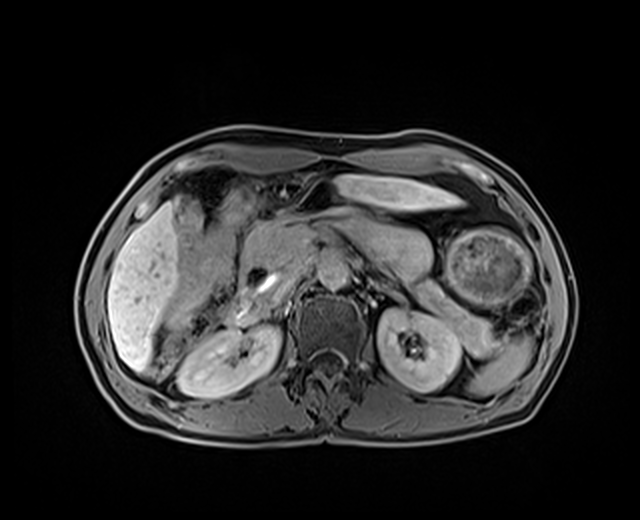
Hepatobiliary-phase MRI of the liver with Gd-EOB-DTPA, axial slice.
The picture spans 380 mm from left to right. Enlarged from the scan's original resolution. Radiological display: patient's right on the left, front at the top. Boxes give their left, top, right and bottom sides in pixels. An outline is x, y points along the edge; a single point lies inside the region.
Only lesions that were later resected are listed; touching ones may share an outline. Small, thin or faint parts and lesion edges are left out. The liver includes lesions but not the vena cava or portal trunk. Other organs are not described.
The liver lies at outline (166, 200) (171, 202) (171, 227) (179, 246) (179, 279) (173, 301) (155, 330) (153, 355) (143, 371) (136, 373) (118, 355) (112, 339) (106, 292) (118, 250) and outline (338, 174) (379, 174) (411, 178) (457, 194) (467, 202) (467, 207) (431, 211) (394, 211) (385, 207) (354, 203) (338, 195) (338, 188) (330, 183). The spleen lies at outline (522, 340) (531, 342) (533, 351) (525, 367) (511, 378) (509, 385) (491, 393) (472, 393) (472, 382) (477, 380) (492, 362) (497, 362) (502, 354) (507, 354) (512, 346). The right paraspinal muscle group (erector spinae) occupies outline (276, 386) (283, 388) (294, 404) (299, 404) (308, 390) (321, 396) (319, 409) (309, 416) (313, 420) (311, 429) (280, 427) (277, 431) (240, 433) (233, 427) (214, 427) (186, 417) (188, 408) (205, 410) (251, 402). The left paraspinal muscle group (erector spinae) is seen at outline (372, 386) (389, 390) (416, 406) (461, 406) (473, 414) (473, 419) (451, 429) (382, 433) (348, 427) (342, 423) (343, 413) (330, 413) (328, 402) (336, 394) (347, 392) (353, 398) (351, 403) (361, 406) (366, 390).
No lesion that was later resected is cut by this slice.